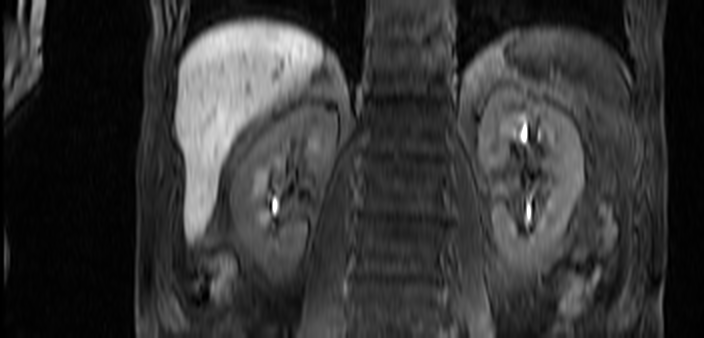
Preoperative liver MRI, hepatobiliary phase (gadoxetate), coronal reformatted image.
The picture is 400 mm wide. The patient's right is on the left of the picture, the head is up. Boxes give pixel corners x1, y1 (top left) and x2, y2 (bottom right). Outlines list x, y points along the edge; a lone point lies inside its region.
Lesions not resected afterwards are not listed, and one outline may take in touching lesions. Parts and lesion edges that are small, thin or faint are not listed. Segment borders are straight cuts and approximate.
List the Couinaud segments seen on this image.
Segments VI and VII.
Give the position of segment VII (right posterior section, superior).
Outline 239,16 288,21 308,32 321,48 315,72 305,83 293,83 274,105 267,105 242,126 175,126 182,54 209,26 236,21.
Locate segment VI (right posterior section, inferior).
Outline 178,127 241,127 221,159 213,204 199,236 192,242 186,241 184,230 182,202 186,191.
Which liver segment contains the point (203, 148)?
Segment VI (right posterior section, inferior).
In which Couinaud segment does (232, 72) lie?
Segment VII (right posterior section, superior).